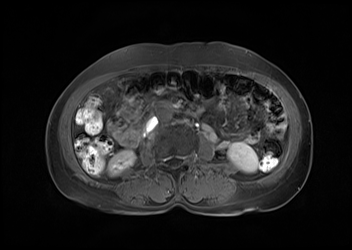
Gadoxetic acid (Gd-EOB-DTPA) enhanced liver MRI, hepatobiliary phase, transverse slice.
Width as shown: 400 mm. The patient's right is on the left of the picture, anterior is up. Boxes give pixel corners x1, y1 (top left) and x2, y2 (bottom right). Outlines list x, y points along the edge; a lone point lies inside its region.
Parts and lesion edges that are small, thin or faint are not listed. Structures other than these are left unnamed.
{"right back muscle group (paraspinal)": "outline 148,176 160,181 166,179 170,180 172,183 170,192 171,196 168,196 166,201 155,201 151,196 149,196 143,200 143,203 135,203 128,201 121,195 120,187 123,183 128,180", "left back muscle group (paraspinal)": "outline 206,171 219,173 224,178 228,178 230,181 233,182 235,184 233,193 225,199 209,201 205,198 192,200 186,196 185,188 187,178 189,176 199,176 201,173"}